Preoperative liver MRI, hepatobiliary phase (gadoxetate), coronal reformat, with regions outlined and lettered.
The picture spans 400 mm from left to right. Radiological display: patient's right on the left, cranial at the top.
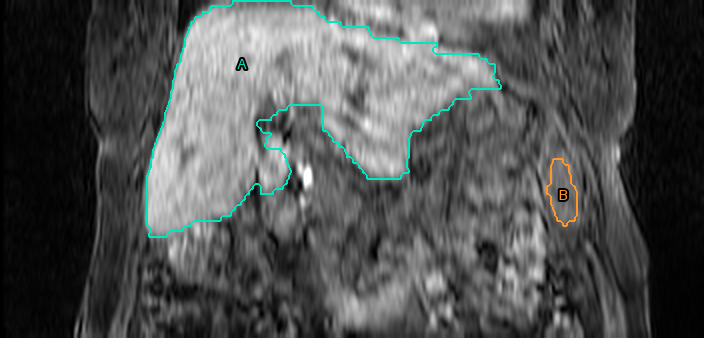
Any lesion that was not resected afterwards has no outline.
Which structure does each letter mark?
A: liver
B: spleen